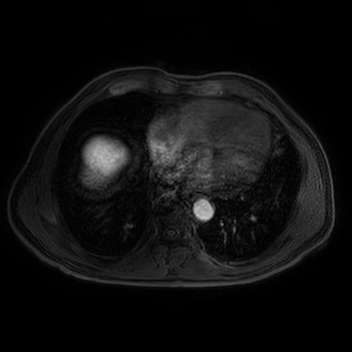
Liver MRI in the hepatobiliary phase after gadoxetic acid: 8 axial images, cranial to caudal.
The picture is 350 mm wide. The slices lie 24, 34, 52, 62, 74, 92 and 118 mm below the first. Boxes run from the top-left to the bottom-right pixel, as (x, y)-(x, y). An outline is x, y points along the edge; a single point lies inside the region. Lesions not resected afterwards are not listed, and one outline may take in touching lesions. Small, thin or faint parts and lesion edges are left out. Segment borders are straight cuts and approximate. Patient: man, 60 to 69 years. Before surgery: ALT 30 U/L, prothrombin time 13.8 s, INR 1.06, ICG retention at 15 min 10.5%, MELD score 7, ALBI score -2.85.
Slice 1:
Cuts segments IV and VIII.
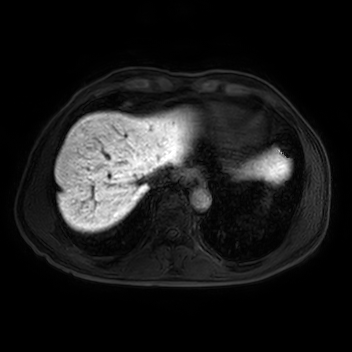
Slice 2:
Cuts segments II, IV, VII and VIII.
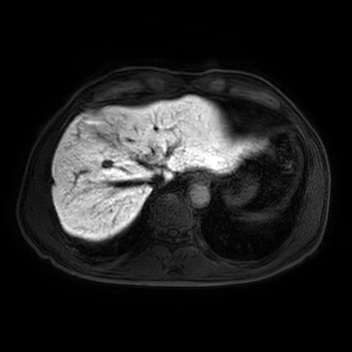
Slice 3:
Cuts segments I, II, IV, VII and VIII.
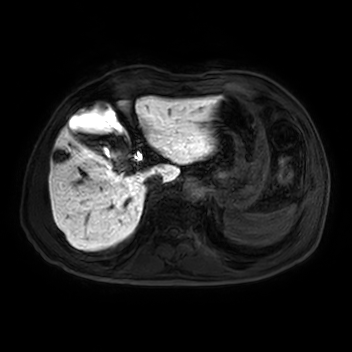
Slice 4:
Cuts segments I, III, V and VI. Focal liver lesion at (51, 147)-(71, 165), in segment V, 21 mm across on this slice, darker than the surrounding parenchyma.
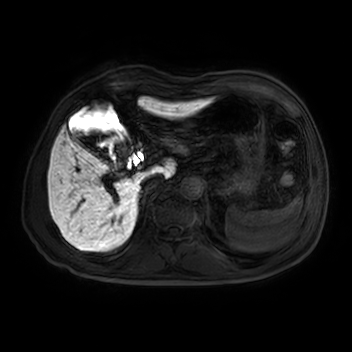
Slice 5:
Cuts segments I, III, V and VI.
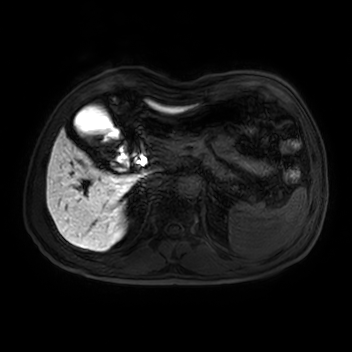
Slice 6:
Cuts segments III, V and VI.
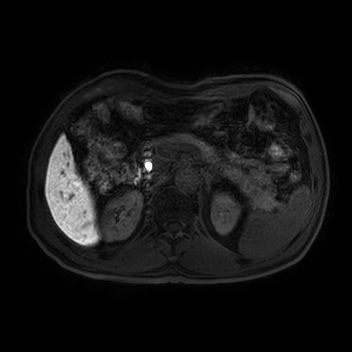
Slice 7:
Cuts segments V and VI.
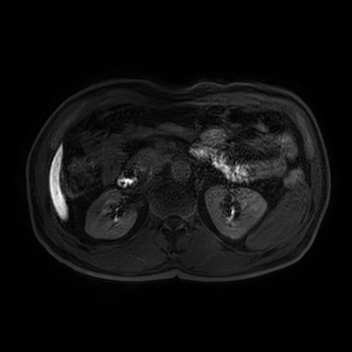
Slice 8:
Cuts the liver.
Impression: focal liver lesion in segment V, up to 21 mm across; later resected. Pathology result on record: hepatocellular carcinoma. Non-tumoral liver on pathology: fibrosis or cirrhosis.
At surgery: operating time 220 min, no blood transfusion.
Outcome: no grade B/C post-hepatectomy liver failure.